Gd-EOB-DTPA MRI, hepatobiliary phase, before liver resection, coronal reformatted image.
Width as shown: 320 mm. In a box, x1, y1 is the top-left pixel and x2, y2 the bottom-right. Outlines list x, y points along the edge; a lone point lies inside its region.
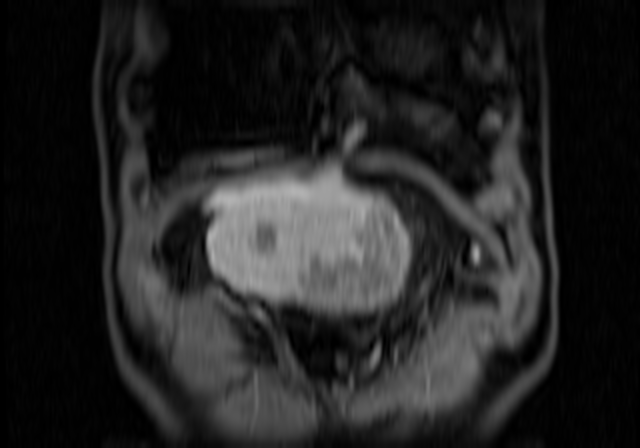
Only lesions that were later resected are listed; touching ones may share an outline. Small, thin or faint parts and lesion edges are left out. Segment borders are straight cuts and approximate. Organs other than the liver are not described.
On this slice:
- Segment III: (339, 247)
- Lesion: box x1=254 y1=217 x2=281 y2=258 and outline 381,196 401,218 397,229 411,253 401,274 403,292 362,314 345,314 342,307 285,307 292,299 298,246 305,252 330,252 333,245 360,252 354,232 364,229 371,203 382,208; in segment III; 74 mm across on this slice (largest piece)